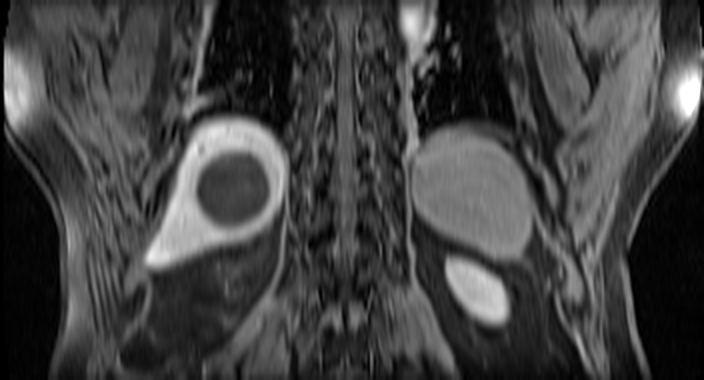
Gadoxetic acid (Gd-EOB-DTPA) enhanced liver MRI, hepatobiliary phase, coronal reformat.
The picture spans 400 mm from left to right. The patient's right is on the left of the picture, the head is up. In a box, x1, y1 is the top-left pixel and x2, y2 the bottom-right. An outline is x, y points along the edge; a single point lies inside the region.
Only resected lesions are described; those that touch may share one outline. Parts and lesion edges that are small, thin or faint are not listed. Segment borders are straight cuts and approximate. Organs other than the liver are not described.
Segment VI: (198, 215). Segment VII lies at (235, 150).
This slice passes through no resected lesion.